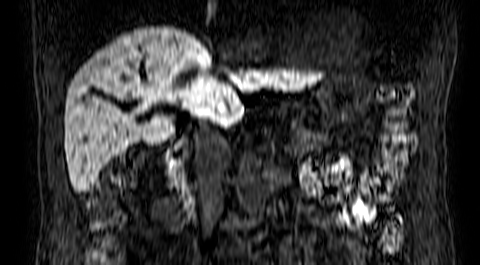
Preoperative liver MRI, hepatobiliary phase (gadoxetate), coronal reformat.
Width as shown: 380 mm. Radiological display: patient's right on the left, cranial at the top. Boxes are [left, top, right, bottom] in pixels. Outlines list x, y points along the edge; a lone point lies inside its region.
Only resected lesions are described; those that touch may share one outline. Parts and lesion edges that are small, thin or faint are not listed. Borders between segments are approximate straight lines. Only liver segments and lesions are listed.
Segment I (caudate lobe): (219, 101). Segment II (left lateral section, superior) is seen at (291, 78). Segment V (right anterior section, inferior) lies at (96, 127). Segment VIII (right anterior section, superior): (171, 58).